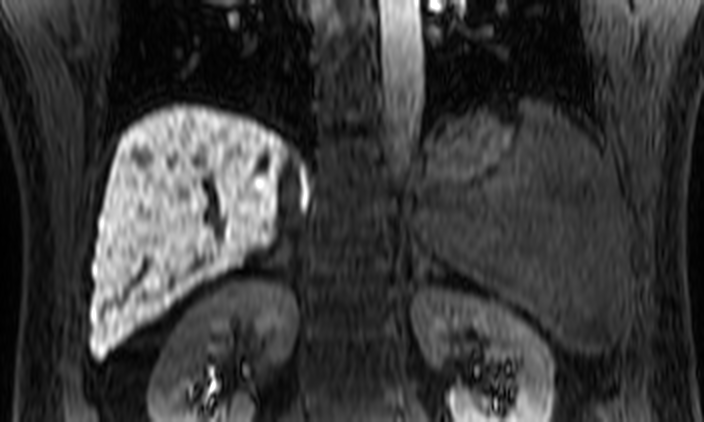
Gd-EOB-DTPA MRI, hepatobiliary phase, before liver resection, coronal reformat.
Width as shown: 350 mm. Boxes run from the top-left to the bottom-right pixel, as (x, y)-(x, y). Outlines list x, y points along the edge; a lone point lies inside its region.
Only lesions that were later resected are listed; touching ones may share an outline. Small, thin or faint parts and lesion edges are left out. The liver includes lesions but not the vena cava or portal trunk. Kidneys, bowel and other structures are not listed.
The liver occupies outline (170, 109) (237, 117) (277, 141) (277, 215) (271, 218) (277, 227) (268, 244) (245, 250) (253, 256) (245, 256) (239, 268) (228, 265) (195, 280) (171, 298) (171, 308) (155, 314) (156, 321) (142, 321) (106, 357) (93, 357) (88, 338) (94, 314) (86, 310) (96, 296) (98, 226) (114, 157) (134, 125). The spleen occupies outline (521, 104) (546, 104) (565, 117) (617, 190) (625, 272) (619, 316) (600, 353) (571, 353) (574, 346) (536, 308) (490, 284) (500, 278) (488, 276) (496, 272) (488, 260) (448, 260) (426, 231) (421, 205) (462, 201) (518, 151).
No lesion that was later resected is cut by this slice.